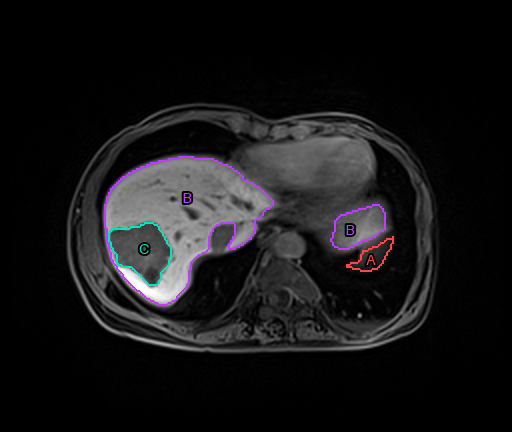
Gadoxetic acid (Gd-EOB-DTPA) enhanced liver MRI, hepatobiliary phase, transverse slice, with lettered outlines.
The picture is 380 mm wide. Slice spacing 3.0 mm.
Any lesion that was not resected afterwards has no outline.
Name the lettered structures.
A: spleen
B: liver
C: hepatic lesion (later resected)